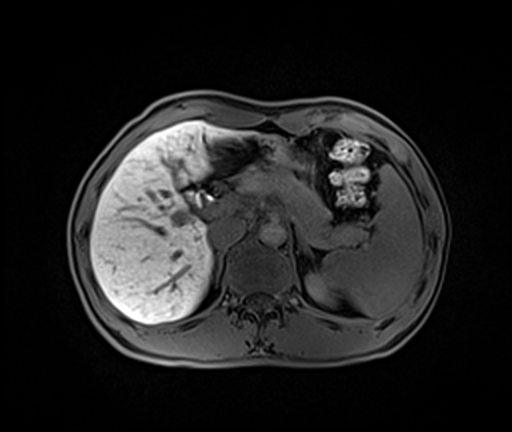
Liver MRI in the hepatobiliary phase after gadoxetic acid, transverse slice.
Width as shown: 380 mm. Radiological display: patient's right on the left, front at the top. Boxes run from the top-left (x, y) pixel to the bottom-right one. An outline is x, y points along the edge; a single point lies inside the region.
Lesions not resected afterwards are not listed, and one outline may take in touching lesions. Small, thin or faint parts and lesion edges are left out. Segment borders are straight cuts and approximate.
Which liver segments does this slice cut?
Segments III, IV, V and VI.
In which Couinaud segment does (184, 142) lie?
Segment IV.